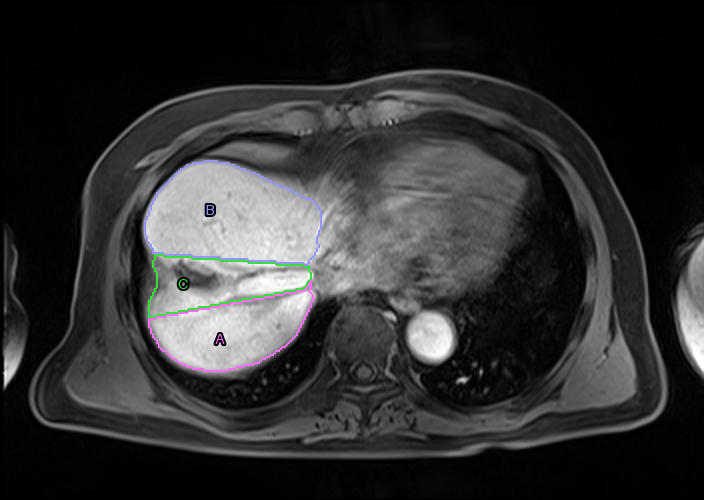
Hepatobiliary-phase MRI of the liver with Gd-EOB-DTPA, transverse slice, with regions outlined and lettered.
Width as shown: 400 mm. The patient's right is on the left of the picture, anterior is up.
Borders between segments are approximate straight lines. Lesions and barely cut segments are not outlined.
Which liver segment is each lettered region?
A: segment VII
B: segment IV
C: segment VIII